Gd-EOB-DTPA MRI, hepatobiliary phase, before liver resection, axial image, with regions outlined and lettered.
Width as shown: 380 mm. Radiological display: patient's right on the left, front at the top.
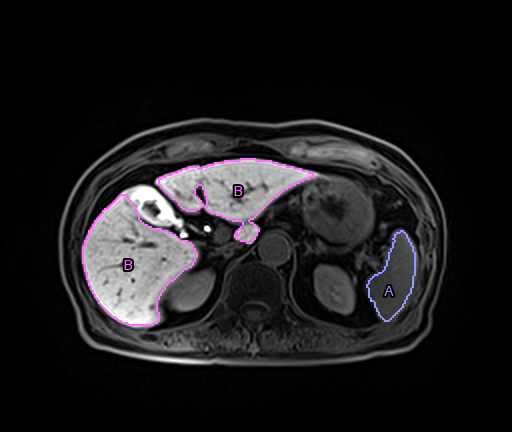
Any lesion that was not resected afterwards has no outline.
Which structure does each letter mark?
A: spleen
B: liver